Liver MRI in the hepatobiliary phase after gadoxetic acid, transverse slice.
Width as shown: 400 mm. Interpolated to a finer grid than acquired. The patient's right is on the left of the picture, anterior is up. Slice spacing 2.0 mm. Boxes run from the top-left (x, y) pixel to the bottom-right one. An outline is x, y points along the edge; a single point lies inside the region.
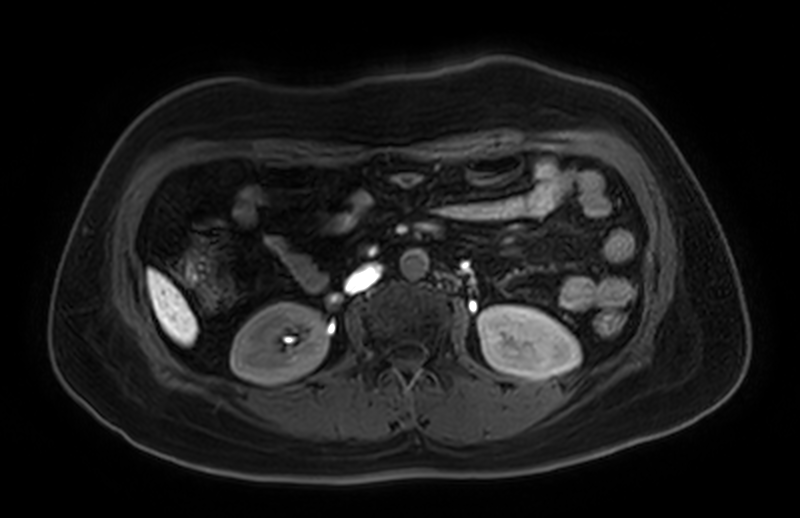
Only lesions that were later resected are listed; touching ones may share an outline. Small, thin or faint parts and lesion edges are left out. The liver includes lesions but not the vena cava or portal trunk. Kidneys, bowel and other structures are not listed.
The liver is seen at outline 150,272 159,274 169,282 191,312 195,320 195,335 191,341 184,343 176,339 160,321 150,295. Right paraspinal musculature: (250, 372) to (397, 435). The left paraspinal musculature occupies (408, 374) to (561, 441).
No lesion that was later resected is cut by this slice.